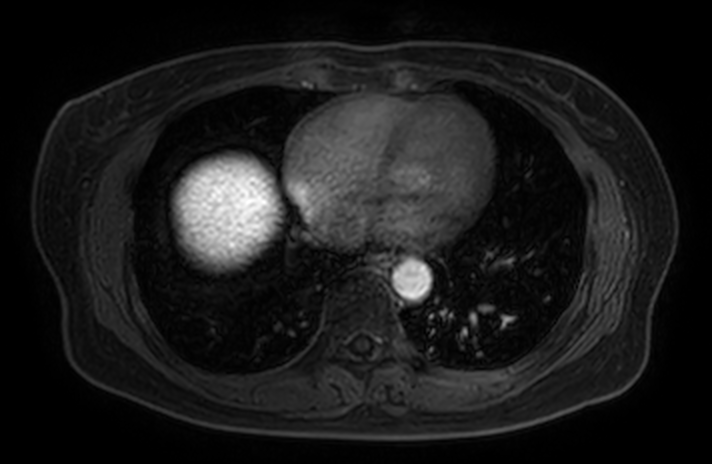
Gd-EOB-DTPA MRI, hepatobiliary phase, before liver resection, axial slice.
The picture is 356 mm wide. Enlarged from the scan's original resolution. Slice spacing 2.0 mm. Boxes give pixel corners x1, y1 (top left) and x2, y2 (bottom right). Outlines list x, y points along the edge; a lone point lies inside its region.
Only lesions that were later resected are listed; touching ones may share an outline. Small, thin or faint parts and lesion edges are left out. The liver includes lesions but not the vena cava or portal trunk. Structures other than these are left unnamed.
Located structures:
- Liver: x1=176 y1=158 x2=275 y2=265